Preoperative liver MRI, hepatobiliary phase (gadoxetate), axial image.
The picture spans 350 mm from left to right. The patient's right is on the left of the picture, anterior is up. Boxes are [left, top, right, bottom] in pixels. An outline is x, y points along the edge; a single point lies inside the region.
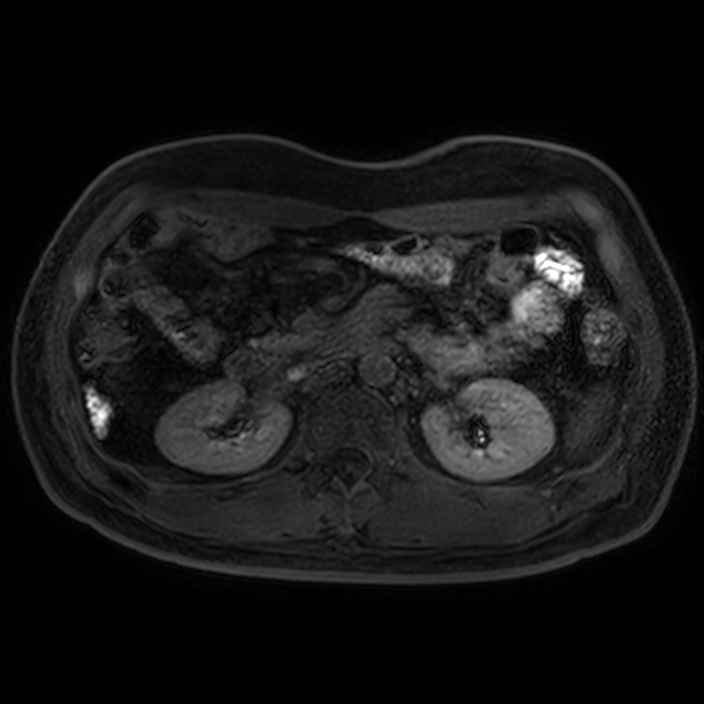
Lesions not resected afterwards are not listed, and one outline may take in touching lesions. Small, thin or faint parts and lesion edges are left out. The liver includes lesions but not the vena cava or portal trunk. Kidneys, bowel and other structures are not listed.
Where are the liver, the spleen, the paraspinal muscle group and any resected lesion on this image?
Liver: outline 88,386 91,386 91,389 100,398 111,402 111,409 113,411 107,418 105,427 103,428 103,439 105,441 96,433 94,424 92,423 92,414 86,403. The spleen occupies [566, 392, 603, 447]. The right paraspinal muscle group lies at [162, 476, 343, 537]. The left paraspinal muscle group lies at [354, 478, 549, 543].
No resected lesion lies on this slice.